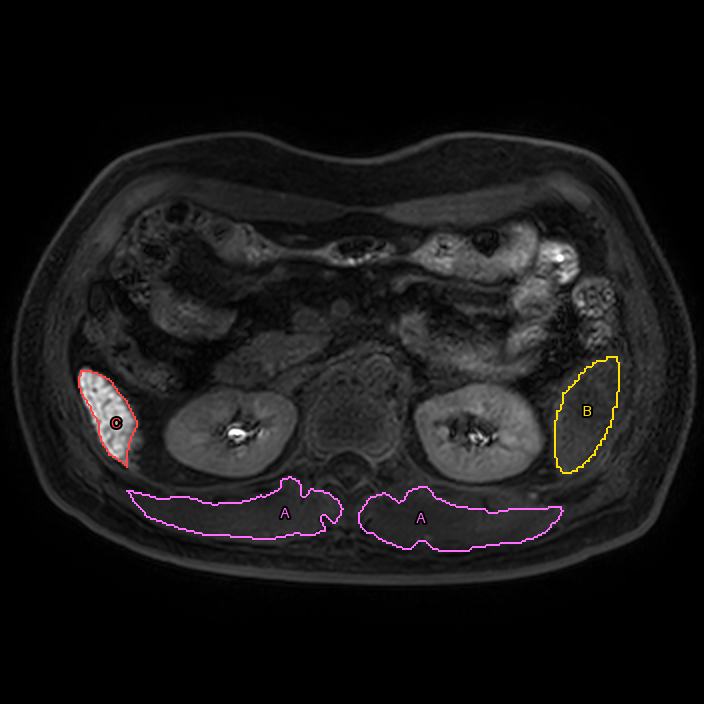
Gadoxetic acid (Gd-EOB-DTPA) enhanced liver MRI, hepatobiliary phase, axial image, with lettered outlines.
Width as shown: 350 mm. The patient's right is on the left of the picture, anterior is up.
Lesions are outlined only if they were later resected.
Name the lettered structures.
A: paraspinal musculature
B: spleen
C: liver